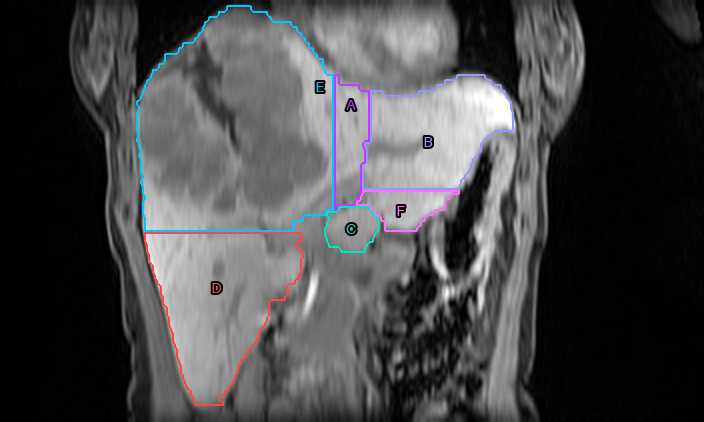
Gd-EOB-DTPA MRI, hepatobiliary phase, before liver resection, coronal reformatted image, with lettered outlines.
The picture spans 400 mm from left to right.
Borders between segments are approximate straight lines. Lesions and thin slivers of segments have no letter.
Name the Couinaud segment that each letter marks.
A: segment 4
B: segment 2
C: segment 1
D: segment 5
E: segment 8
F: segment 3